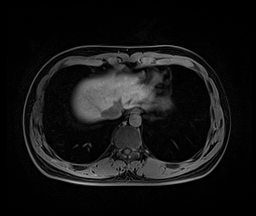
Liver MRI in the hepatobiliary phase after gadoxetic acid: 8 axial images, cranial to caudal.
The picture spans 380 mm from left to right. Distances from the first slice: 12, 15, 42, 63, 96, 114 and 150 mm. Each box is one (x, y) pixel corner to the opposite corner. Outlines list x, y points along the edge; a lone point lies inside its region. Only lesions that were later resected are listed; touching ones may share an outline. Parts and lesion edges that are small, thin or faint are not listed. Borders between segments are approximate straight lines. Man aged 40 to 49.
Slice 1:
Shows segments II, IV, VII and VIII.
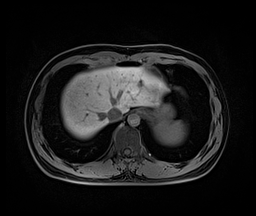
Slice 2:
Shows segments I, II, IV, VII and VIII. Focal liver lesion at (137, 80) to (143, 86), in segment II, measuring 12 mm on this slice, darker than the surrounding parenchyma.
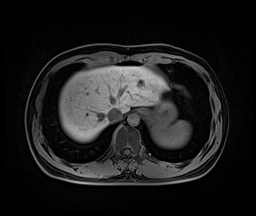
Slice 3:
Shows segments I, II, IV, VII and VIII. Focal liver lesion at (137, 80) to (144, 87), located in segment II, 14 mm across on this slice, hypointense to the surrounding liver.
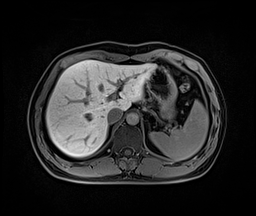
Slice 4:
Shows segments I, III, IV, VII and VIII.
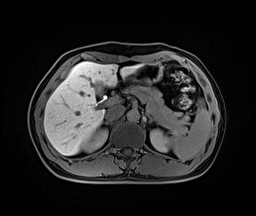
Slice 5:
Shows segments III, IV, V and VI.
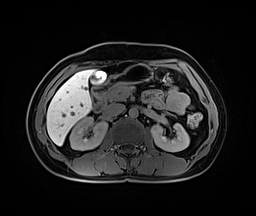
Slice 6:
Shows segments V and VI.
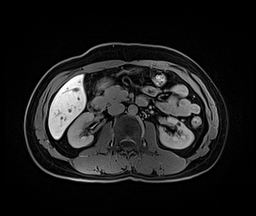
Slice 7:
Shows segments V and VI.
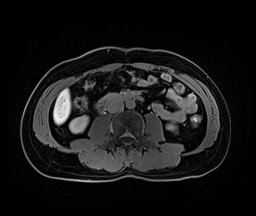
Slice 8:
Shows the liver.
Impression: focal liver lesion in segment II, up to 14 mm across; later resected. Histology of the resected specimen: hepatocellular carcinoma following interventional therapy. Non-tumoral liver on pathology: fibrosis or cirrhosis.